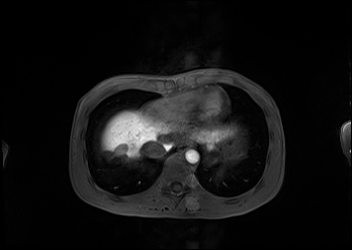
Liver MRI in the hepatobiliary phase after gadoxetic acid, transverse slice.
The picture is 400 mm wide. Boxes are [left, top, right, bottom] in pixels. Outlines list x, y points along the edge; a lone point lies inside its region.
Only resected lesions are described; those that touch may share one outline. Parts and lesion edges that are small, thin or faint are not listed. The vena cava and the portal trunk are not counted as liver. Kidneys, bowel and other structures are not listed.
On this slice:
- Liver: outline 124,111 140,111 148,115 161,117 169,125 171,136 163,141 159,141 156,138 154,141 149,141 143,145 142,152 139,156 130,157 129,160 123,164 112,164 107,162 102,155 102,134 107,123 115,115 and outline 225,128 233,128 235,129 234,135 216,143 212,148 209,148 205,143 199,143 190,138 190,135 194,130 194,129 199,129 203,131 210,131 211,130 224,129
- Liver lesion: outline 123,142 126,142 128,145 126,154 129,156 129,160 123,164 112,164 107,162 102,155 103,151 111,151; measuring 33 mm on this slice; hypointense to the surrounding liver